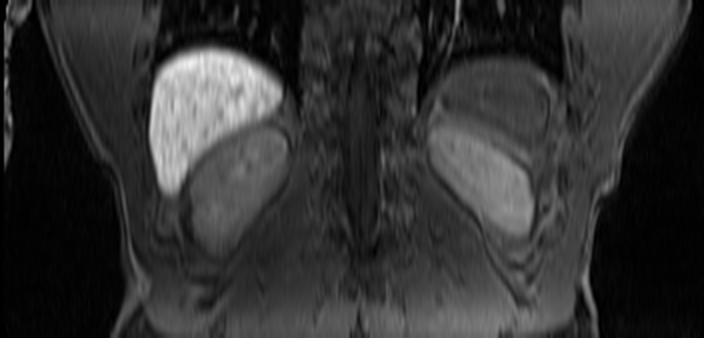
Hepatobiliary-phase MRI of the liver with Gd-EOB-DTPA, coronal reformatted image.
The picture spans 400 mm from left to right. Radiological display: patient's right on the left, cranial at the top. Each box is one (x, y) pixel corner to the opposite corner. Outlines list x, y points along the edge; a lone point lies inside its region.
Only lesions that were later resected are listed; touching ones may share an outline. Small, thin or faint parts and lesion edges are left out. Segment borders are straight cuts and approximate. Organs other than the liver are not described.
Segment VI (right posterior section, inferior) occupies outline 149,132 229,132 229,135 219,136 209,151 203,152 191,165 179,194 164,194 158,183 154,159 150,157. Segment VII (right posterior section, superior) is seen at outline 190,48 229,48 241,58 264,63 267,72 281,85 279,104 273,114 263,115 254,126 239,126 236,131 150,131 150,101 160,70 181,53 188,53.
This slice passes through no resected lesion.